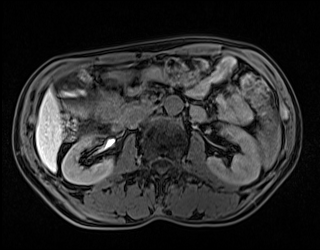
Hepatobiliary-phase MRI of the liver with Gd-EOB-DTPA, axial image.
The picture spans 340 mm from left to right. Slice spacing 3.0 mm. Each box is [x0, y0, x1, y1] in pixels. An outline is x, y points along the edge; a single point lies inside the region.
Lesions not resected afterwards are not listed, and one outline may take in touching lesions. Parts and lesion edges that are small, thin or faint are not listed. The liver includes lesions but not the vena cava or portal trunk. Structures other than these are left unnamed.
Liver: outline 51,84 55,93 60,118 60,144 56,152 56,168 54,171 51,170 42,160 36,139 37,116. The spleen is seen at outline 271,121 273,122 279,132 279,145 277,148 274,162 270,167 267,167 264,164 264,152 263,146 261,145 261,134 270,124. The right paraspinal musculature occupies outline 135,181 142,189 150,184 153,186 154,202 146,215 138,218 133,218 127,214 123,216 94,215 86,208 84,204 86,195 95,192 112,193 124,184 127,187 132,186. The left paraspinal musculature lies at outline 191,182 196,186 197,191 204,186 213,191 237,194 238,203 232,210 218,215 199,212 196,208 189,215 173,213 165,202 166,195 172,191 174,184 185,190.
No lesion that was later resected is cut by this slice.